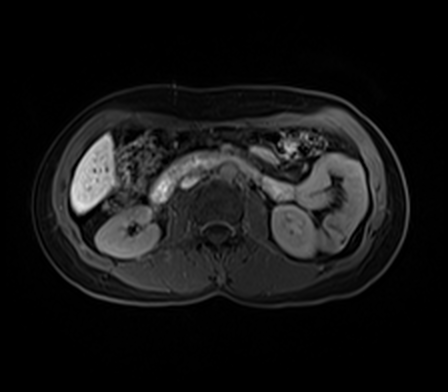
Gadoxetic acid (Gd-EOB-DTPA) enhanced liver MRI, hepatobiliary phase, transverse slice.
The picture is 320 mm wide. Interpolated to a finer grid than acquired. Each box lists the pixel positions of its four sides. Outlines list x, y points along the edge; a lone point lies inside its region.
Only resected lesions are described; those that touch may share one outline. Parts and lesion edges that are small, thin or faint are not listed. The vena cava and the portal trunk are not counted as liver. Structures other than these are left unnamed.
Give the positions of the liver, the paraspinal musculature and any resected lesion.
The liver occupies left=72, top=136, right=113, bottom=211. The right paraspinal musculature lies at left=112, top=248, right=215, bottom=291. The left paraspinal musculature is seen at left=226, top=250, right=315, bottom=291.